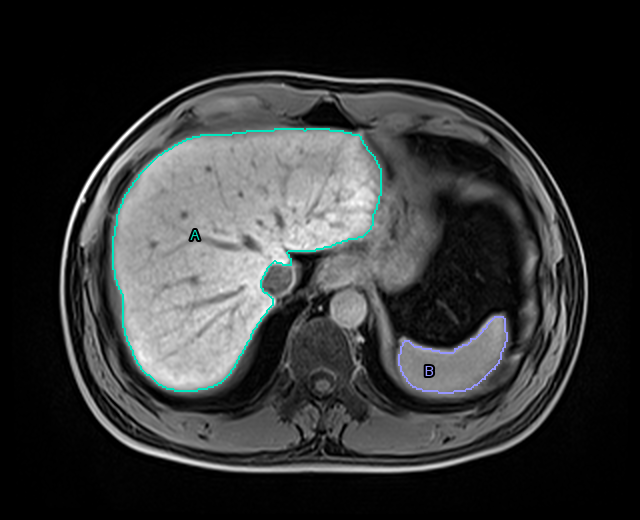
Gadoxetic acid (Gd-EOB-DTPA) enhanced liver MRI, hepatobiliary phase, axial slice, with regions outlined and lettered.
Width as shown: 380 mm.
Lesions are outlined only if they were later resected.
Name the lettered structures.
A: liver
B: spleen